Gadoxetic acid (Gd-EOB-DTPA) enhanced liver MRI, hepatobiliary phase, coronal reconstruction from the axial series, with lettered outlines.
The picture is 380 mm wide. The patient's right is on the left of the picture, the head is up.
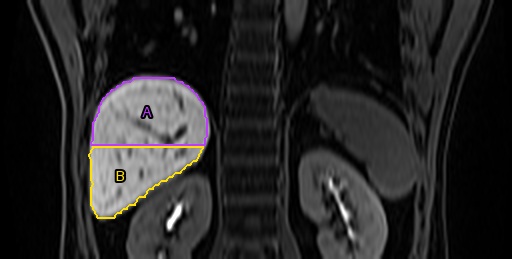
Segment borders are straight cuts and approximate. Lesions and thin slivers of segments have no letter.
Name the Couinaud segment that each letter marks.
A: segment VII
B: segment VI